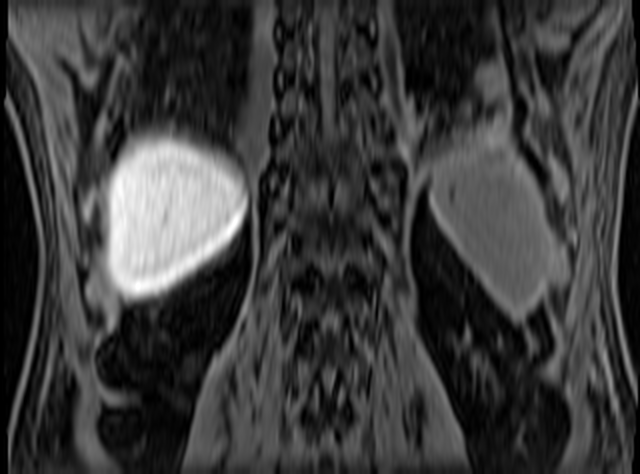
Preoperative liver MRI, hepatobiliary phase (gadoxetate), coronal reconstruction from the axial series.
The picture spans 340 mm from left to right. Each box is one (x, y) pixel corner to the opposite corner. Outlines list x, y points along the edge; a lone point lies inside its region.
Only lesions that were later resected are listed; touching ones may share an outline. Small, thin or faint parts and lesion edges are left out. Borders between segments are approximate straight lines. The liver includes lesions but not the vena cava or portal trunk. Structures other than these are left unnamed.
{"liver": "(104, 138) to (249, 295)", "spleen": "outline 497,119 505,123 475,136 502,138 517,159 553,258 518,322 515,309 496,301 456,248 436,215 430,189 434,166 458,149 458,133 467,125 495,125"}
No resected lesion lies on this slice.